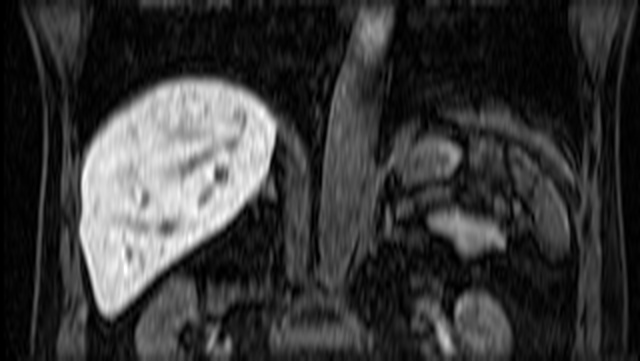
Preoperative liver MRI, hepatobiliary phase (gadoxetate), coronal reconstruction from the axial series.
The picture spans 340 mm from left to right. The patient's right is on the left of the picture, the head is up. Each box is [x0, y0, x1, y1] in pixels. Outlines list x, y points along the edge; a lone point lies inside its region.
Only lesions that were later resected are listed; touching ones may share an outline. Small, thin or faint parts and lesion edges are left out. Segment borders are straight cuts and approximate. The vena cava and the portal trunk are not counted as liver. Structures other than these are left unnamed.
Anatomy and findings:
- Liver: outline 153,79 226,79 229,85 242,85 267,108 275,125 275,145 267,179 243,212 216,236 209,236 192,253 155,275 116,321 105,321 98,314 80,241 84,153 100,119 109,118 117,107 126,107 150,88
- Spleen: outline 507,147 518,147 527,158 531,159 533,167 537,170 537,179 533,179 530,185 521,185 522,176 510,173 514,167 514,153 507,151 and outline 540,181 553,181 557,195 567,210 569,246 561,258 550,258 540,241 540,227 536,224 534,207 534,193